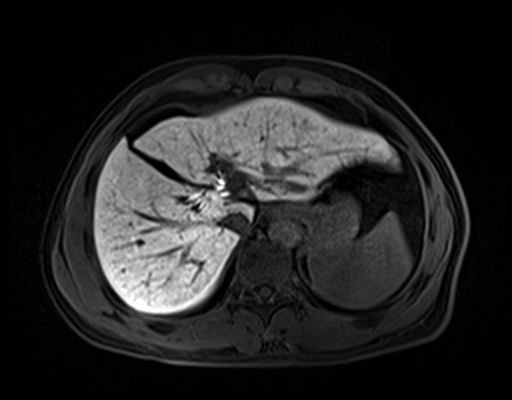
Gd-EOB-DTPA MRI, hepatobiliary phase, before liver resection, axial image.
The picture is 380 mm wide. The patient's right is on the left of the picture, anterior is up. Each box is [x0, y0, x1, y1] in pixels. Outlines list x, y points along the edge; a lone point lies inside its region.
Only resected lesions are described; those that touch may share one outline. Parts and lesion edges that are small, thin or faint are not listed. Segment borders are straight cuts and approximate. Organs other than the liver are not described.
Segment I is seen at outline 234,202 247,202 248,204 251,204 253,206 253,217 251,219 248,219 243,213 238,213 237,211 230,211 228,209 228,206 230,204 233,204. Segment II is seen at outline 258,98 289,100 330,122 371,132 389,146 393,157 360,157 346,161 326,175 305,199 258,199 252,189 252,178 230,159 228,148 212,119 216,114. Segment IV lies at outline 170,118 213,120 229,157 220,157 215,153 209,156 207,171 213,176 209,183 196,183 182,177 165,161 140,151 134,145 142,134. Segment VII: outline 210,222 222,230 233,232 237,236 237,241 215,276 213,289 205,297 175,311 142,311 122,299 108,281 100,263 96,244 137,240 182,226. Segment VIII is seen at outline 122,140 130,152 162,176 189,190 187,195 181,196 181,201 192,212 199,214 210,202 217,200 225,213 209,223 182,225 137,239 96,243 94,206 98,180 108,156.
This slice passes through no resected lesion.